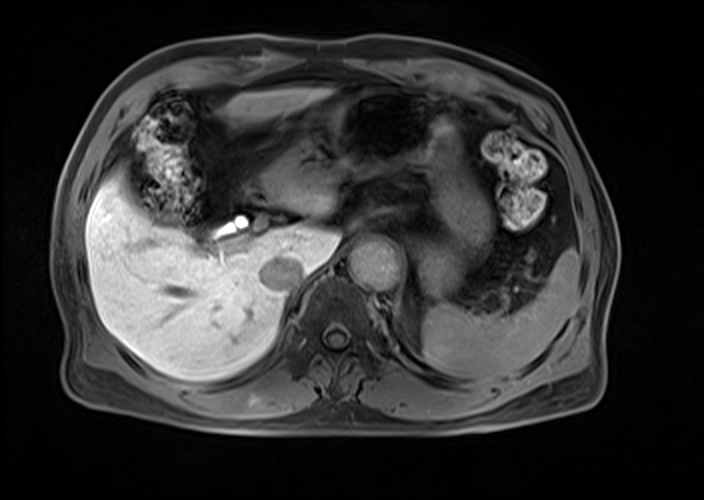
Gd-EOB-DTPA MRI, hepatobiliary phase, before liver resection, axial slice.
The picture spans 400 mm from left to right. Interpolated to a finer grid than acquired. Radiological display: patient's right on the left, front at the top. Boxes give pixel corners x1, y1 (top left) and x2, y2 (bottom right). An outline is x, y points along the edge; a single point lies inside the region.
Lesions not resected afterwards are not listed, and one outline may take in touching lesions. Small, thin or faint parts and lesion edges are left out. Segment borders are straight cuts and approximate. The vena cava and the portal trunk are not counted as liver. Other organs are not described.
The liver is seen at outline 112,172 121,174 123,187 154,224 189,234 202,254 214,258 245,252 272,228 309,226 341,232 331,257 309,275 297,261 285,257 274,257 263,266 259,283 278,292 287,290 279,333 267,355 227,379 180,381 148,365 106,329 88,281 84,230 94,194 and box x1=220 y1=88 x2=333 y2=123. The spleen occupies outline 564,252 577,254 575,289 571,290 567,313 525,363 503,373 466,375 440,367 424,353 424,318 430,310 453,308 472,318 517,316 533,306 546,289.
This slice passes through no resected lesion.